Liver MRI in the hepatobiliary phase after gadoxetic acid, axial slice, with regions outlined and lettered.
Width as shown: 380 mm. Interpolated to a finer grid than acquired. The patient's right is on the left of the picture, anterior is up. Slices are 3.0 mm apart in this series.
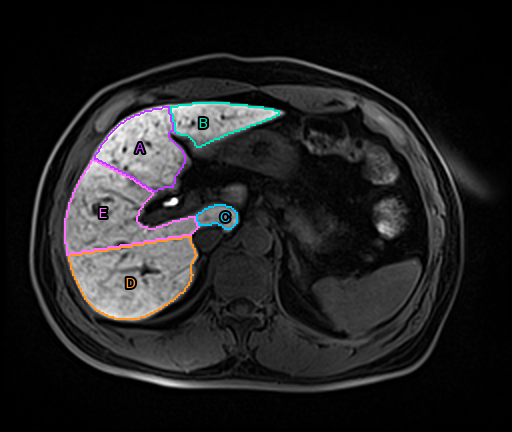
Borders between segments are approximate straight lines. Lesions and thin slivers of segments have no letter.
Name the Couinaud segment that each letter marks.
A: segment 4
B: segment 3
C: segment 1
D: segment 6
E: segment 5